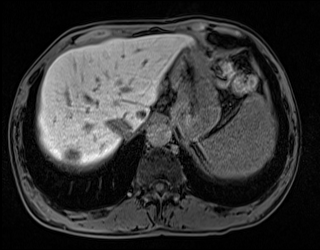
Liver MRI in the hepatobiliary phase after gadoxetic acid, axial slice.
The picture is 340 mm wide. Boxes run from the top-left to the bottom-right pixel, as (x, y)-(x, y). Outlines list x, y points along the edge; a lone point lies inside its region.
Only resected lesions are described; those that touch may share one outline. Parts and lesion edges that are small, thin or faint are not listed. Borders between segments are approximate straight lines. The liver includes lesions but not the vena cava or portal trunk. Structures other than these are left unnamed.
The liver lies at (38, 34)-(194, 167). The spleen occupies (204, 97)-(273, 174). The liver lesion lies at (62, 148)-(81, 167), in segment 7, 22 mm across on this slice, hypointense to the surrounding liver.